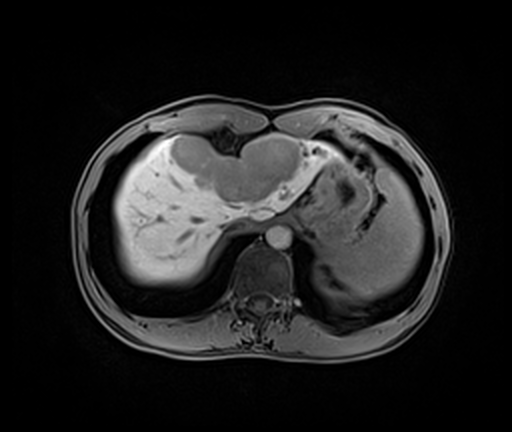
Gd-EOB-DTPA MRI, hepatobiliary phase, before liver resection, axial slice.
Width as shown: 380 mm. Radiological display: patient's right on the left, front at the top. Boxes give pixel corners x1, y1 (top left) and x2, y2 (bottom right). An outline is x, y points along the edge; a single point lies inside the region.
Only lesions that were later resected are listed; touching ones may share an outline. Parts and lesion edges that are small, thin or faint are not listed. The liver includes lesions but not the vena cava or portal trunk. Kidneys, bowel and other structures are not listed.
The liver lies at x1=116 y1=134 x2=337 y2=281. The spleen lies at x1=330 y1=168 x2=421 y2=295. The focal liver lesion occupies x1=170 y1=136 x2=299 y2=201, 97 mm across on this slice, darker than the surrounding parenchyma.